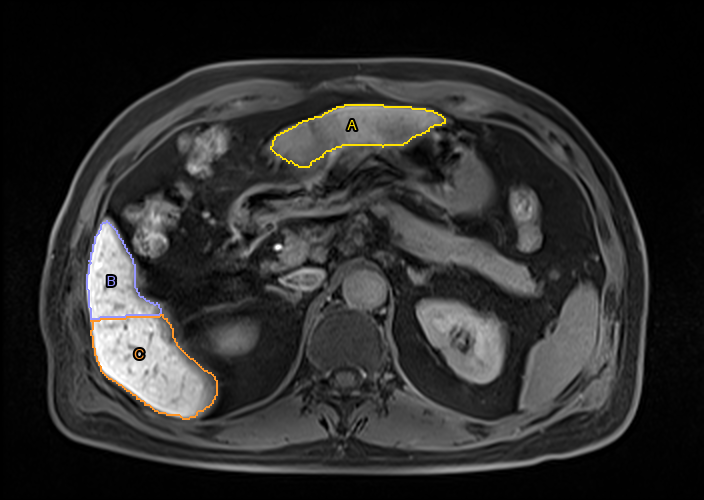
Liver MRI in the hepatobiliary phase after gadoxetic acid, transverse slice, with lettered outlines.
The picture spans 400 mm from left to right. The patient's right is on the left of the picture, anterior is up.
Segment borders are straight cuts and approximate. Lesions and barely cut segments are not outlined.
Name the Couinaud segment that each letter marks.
A: segment III
B: segment V
C: segment VI